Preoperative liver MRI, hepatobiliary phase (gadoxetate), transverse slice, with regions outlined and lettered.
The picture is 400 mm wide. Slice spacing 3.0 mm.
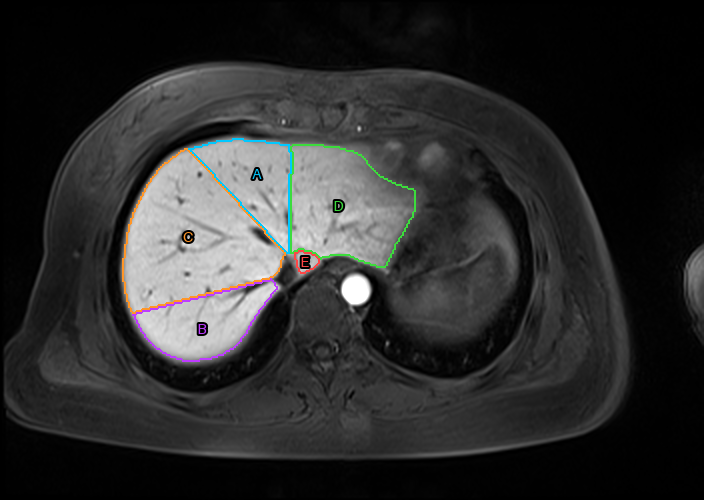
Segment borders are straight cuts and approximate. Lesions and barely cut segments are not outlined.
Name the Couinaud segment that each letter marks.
A: segment IV (left medial section)
B: segment VII (right posterior section, superior)
C: segment VIII (right anterior section, superior)
D: segment II (left lateral section, superior)
E: segment I (caudate lobe)